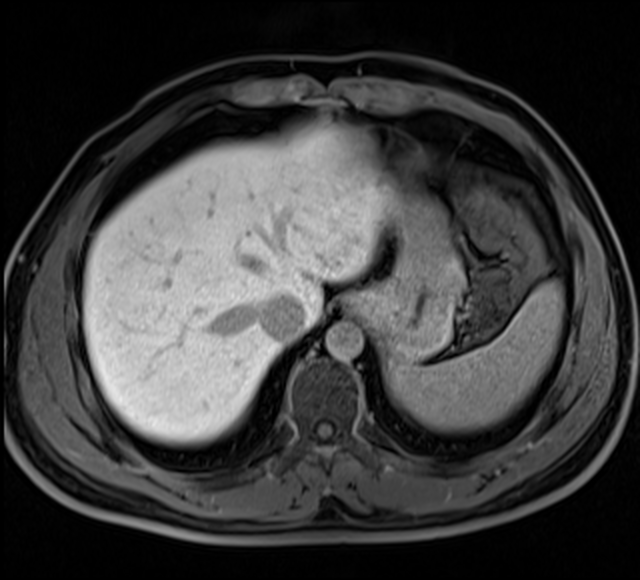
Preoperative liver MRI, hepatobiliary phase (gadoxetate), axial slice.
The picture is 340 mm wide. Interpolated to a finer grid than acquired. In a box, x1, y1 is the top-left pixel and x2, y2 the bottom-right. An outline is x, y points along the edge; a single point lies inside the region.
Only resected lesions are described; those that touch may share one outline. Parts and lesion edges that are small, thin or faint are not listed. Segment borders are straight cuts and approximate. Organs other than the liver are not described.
Findings:
- Segment I: x1=280 y1=274 x2=323 y2=327
- Segment II: x1=284 y1=126 x2=393 y2=279
- Segment IV: outline 282,142 297,273 288,275 278,285 150,184 210,148
- Segment VII: x1=88 y1=318 x2=279 y2=441
- Segment VIII: outline 148,184 279,286 279,293 259,306 259,317 86,331 84,296 92,244 102,226
No lesion that was later resected is cut by this slice.